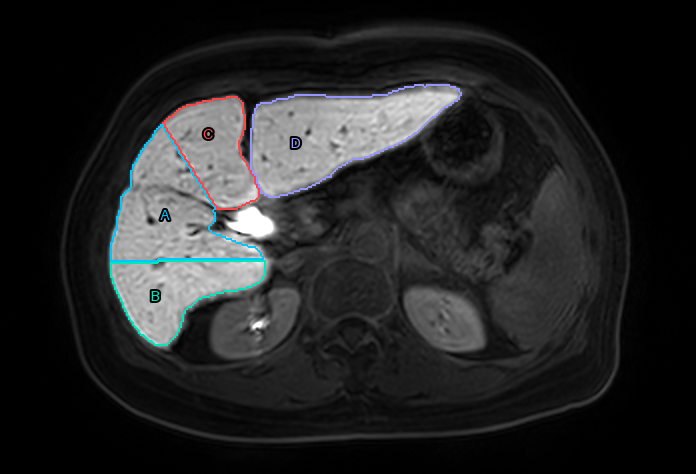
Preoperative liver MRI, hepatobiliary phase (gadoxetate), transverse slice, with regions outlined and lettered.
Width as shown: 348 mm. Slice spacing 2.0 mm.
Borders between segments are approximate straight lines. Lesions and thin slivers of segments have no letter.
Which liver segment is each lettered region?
A: segment 5
B: segment 6
C: segment 4
D: segment 3